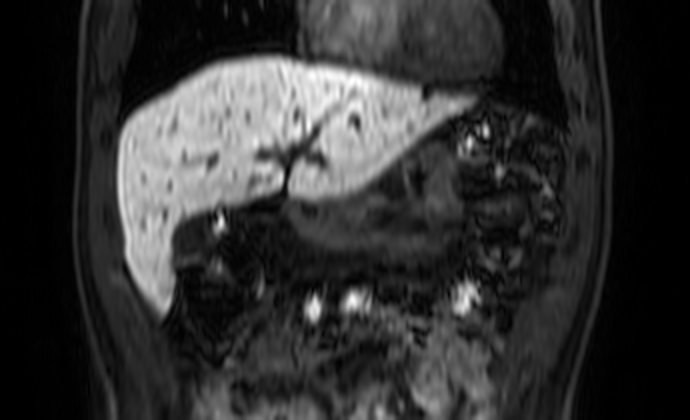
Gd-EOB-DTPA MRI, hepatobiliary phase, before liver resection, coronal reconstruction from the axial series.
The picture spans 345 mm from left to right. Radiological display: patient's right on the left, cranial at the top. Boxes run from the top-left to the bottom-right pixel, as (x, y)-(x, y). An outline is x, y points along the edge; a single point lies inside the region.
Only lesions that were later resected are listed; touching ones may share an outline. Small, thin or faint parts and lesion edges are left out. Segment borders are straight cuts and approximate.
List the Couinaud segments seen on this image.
Segments 2, 3, 4, 5 and 8.
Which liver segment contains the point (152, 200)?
Segment 5.
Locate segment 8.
Outline (215, 64) (207, 166) (118, 167) (120, 137) (130, 117) (145, 104).
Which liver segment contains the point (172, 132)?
Segment 8.
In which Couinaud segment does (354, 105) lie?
Segment 2.